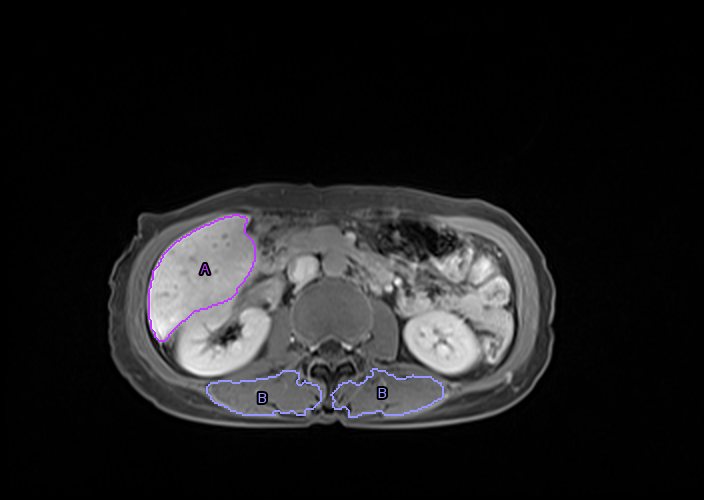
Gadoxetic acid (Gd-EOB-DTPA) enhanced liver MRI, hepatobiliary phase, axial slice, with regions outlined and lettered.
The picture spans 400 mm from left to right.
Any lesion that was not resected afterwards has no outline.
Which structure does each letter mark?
A: liver
B: paraspinal muscle group (erector spinae)